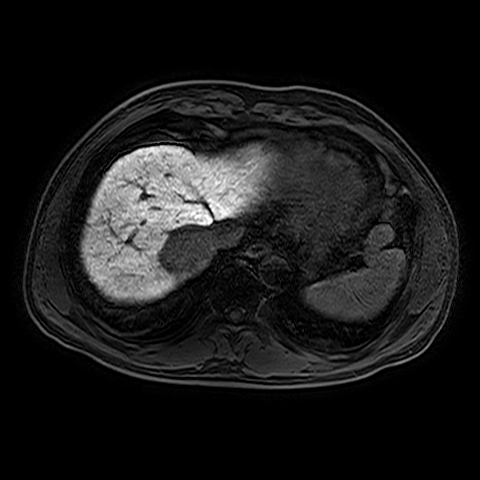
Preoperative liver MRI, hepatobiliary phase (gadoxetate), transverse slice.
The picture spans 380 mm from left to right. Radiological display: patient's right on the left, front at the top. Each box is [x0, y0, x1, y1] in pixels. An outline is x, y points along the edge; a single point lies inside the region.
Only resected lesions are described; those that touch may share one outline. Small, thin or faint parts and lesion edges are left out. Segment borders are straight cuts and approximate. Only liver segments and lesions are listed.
S2: [203, 145, 273, 217]. S4: outline 156,146 180,147 195,156 202,157 210,209 206,202 202,203 211,219 126,156 139,149. S7 is seen at outline 203,229 208,229 214,235 216,252 213,258 203,269 197,269 177,280 165,292 149,299 117,300 106,295 91,277 85,263 83,253. S8 is seen at outline 124,157 209,219 210,221 203,225 207,228 83,252 94,197 112,166. The hepatic lesion lies at [157, 226, 216, 273], located in S7, measuring 51 mm on this slice, hypointense to the surrounding liver.